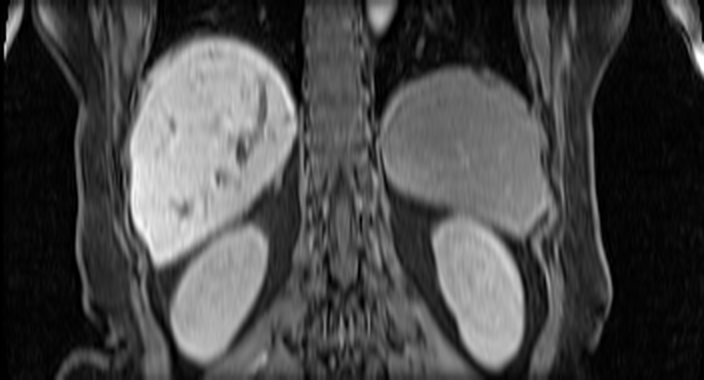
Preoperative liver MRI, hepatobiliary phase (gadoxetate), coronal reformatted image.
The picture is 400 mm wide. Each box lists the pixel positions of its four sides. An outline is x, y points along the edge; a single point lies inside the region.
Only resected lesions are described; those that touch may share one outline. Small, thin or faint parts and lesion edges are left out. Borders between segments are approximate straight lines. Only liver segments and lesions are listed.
{"S6": "(174, 206)", "S7": "(215, 101)"}